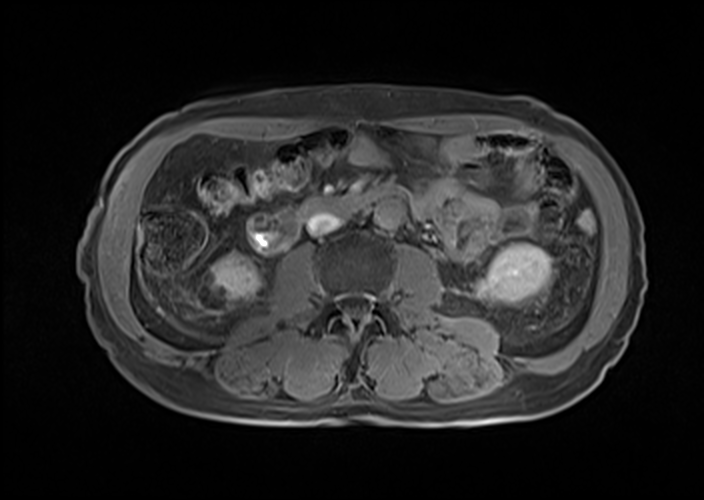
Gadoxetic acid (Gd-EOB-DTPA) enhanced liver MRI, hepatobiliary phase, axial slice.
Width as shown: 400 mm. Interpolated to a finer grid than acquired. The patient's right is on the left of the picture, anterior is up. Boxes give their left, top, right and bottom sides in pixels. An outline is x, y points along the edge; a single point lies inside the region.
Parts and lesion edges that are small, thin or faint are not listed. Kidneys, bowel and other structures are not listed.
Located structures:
- Right paraspinal musculature: left=218, top=336, right=341, bottom=399
- Left paraspinal musculature: left=368, top=334, right=501, bottom=401